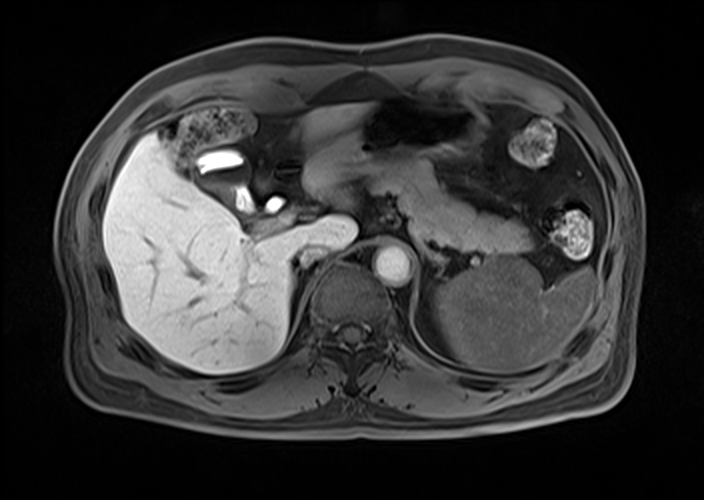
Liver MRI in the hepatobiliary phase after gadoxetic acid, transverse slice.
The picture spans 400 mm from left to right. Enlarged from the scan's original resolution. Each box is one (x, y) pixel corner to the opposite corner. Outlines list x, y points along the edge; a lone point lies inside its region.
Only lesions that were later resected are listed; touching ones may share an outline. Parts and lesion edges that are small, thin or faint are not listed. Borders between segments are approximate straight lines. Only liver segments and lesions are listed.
Segment I lies at (334, 232). Segment III is seen at (318, 175). Segment V lies at (157, 226). Segment VI: (222, 324).
No lesion that was later resected is cut by this slice.